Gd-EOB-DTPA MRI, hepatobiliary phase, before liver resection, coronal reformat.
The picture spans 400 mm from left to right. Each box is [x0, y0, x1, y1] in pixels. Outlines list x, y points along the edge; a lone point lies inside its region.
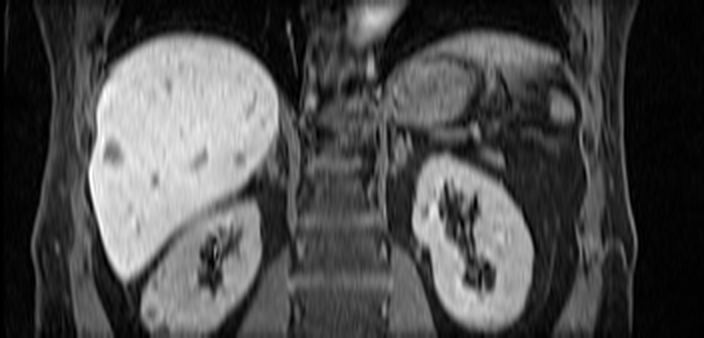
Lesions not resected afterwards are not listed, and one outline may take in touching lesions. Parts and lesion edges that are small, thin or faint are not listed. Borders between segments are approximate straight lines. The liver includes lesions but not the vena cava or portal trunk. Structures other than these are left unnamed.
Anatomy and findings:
- Liver: outline 173,32 232,42 235,48 241,48 243,53 254,58 269,75 277,96 277,125 263,157 239,188 221,194 218,200 175,226 127,284 116,273 106,252 90,188 90,165 98,141 98,107 104,85 116,64 134,53 143,42 170,37
- Spleen: outline 553,100 568,100 569,101 569,109 571,114 570,115 565,115 563,117 563,120 556,120 556,117 552,114 552,101
- Lesion: outline 105,137 116,137 125,149 125,162 120,168 107,168 102,162; in segment VI; 20 mm across on this slice; hypointense to the surrounding liver